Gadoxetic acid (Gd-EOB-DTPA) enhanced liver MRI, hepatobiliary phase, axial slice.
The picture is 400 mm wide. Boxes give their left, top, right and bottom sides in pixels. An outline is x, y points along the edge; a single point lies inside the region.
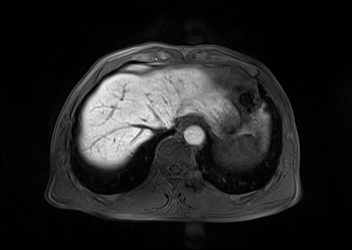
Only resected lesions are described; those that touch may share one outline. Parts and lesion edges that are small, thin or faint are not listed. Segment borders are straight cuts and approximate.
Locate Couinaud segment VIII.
Outline (125, 71) (135, 86) (138, 88) (145, 100) (148, 102) (155, 114) (157, 114) (161, 121) (158, 123) (158, 126) (151, 128) (144, 127) (82, 115) (83, 106) (89, 95) (109, 76).
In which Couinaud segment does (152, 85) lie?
Couinaud segment IV.
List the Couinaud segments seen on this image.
Couinaud segments I, II, IV, VII and VIII.